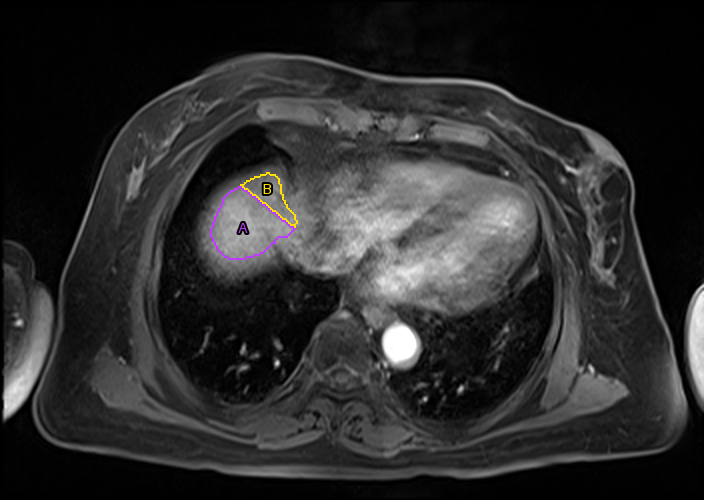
Liver MRI in the hepatobiliary phase after gadoxetic acid, axial slice, with lettered outlines.
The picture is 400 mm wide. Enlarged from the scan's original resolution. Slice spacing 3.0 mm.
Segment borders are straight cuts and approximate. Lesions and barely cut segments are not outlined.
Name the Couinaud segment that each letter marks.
A: segment VIII
B: segment IV